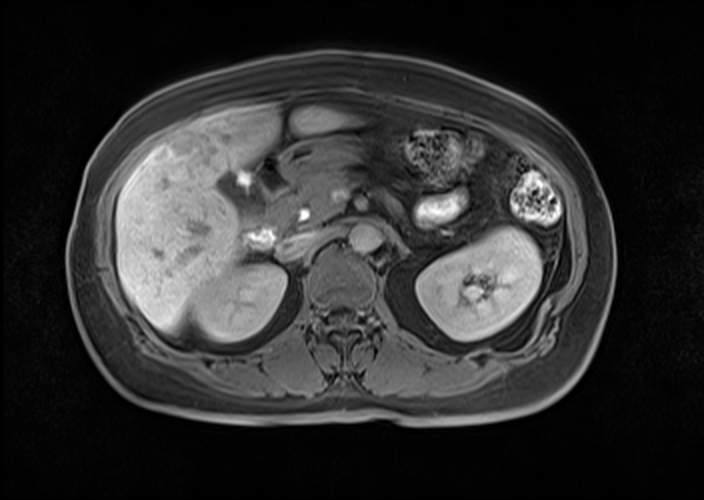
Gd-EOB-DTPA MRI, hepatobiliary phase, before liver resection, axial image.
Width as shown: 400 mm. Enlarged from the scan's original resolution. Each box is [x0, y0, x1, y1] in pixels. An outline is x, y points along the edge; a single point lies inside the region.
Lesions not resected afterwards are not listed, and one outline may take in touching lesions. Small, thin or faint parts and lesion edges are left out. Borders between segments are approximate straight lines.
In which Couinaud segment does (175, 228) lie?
Segment V.
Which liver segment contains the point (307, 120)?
Segment III.
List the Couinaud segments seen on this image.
Segments III, IV, V and VI.
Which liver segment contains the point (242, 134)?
Segment IV.